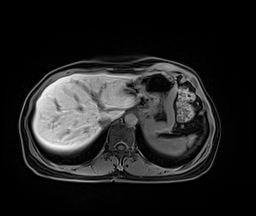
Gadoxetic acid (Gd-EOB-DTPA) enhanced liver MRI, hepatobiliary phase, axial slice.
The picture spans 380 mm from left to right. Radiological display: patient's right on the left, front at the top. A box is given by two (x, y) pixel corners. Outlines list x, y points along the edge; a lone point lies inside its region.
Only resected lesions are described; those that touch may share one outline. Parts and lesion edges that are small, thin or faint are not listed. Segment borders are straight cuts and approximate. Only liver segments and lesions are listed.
Findings:
- Segment I: (101, 109)-(123, 120)
- Segment III: (96, 74)-(136, 109)
- Segment IV: outline (73, 74) (95, 75) (98, 93) (92, 93) (91, 98) (96, 103) (98, 108) (101, 111) (100, 116) (85, 107) (76, 98) (69, 94) (55, 82) (60, 78)
- Segment VII: outline (95, 123) (98, 123) (100, 127) (98, 133) (89, 142) (70, 150) (59, 150) (46, 146) (39, 140) (34, 131) (47, 132) (68, 130)
- Segment VIII: outline (54, 82) (61, 89) (76, 99) (85, 108) (100, 117) (98, 121) (68, 129) (47, 131) (34, 130) (33, 120) (36, 113) (36, 103) (44, 90)
No lesion that was later resected is cut by this slice.